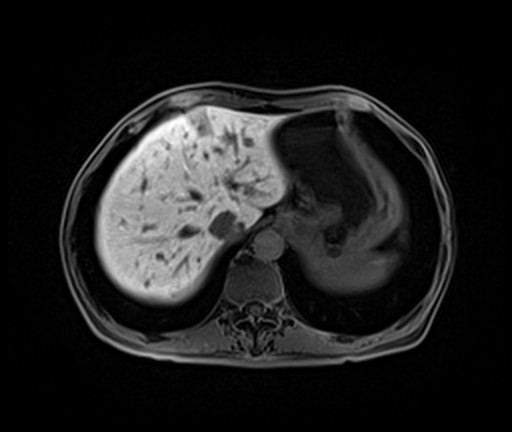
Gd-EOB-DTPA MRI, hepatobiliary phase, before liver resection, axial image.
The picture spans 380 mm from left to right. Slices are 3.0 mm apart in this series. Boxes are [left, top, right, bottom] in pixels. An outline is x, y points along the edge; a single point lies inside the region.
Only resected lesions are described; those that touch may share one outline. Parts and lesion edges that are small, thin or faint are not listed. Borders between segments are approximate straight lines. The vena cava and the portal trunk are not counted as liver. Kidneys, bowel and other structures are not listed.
The liver lies at [96, 104, 287, 299]. The spleen occupies [344, 256, 391, 289]. The hepatic lesion is seen at [198, 124, 209, 135], measuring 10 mm on this slice, hypointense to the surrounding liver.